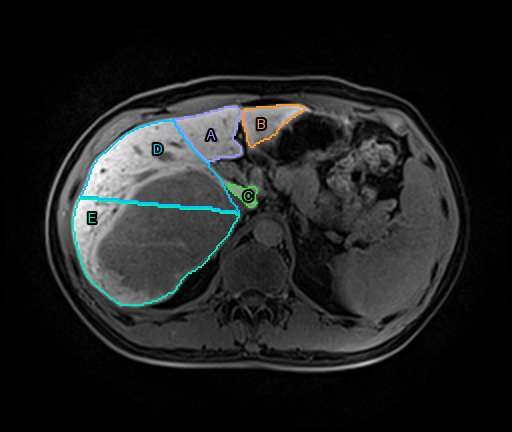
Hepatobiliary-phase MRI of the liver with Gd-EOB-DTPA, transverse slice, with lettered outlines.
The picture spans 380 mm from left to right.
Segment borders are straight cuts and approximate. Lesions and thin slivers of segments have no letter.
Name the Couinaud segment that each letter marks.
A: Couinaud segment IV
B: Couinaud segment III
C: Couinaud segment I
D: Couinaud segment VIII
E: Couinaud segment VII